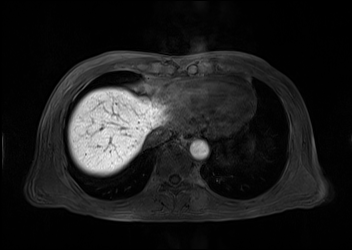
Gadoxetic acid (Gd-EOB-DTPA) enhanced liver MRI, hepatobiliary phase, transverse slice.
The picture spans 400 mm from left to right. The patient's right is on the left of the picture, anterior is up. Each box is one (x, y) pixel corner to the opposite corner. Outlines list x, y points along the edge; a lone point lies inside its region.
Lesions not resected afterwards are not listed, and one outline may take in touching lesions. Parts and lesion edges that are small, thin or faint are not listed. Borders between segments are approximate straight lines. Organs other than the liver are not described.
{"segment II (left lateral section, superior)": "outline 152,102 160,104 164,108 164,110 165,111 165,118 164,119 163,122 160,124 158,124 158,120 157,119 157,117 156,116 156,114 155,113 155,110 154,109 154,107 153,106", "segment IV (left medial section)": "outline 99,89 125,90 135,95 138,98 151,101 157,120 157,125 154,128 150,129 141,122 93,91", "segment VII (right posterior section, superior)": "outline 131,143 142,143 142,144 136,153 121,167 108,173 93,173 86,170 75,161 69,147 69,146", "segment VIII (right anterior section, superior)": "outline 89,92 94,92 148,128 150,130 144,136 142,142 69,145 68,128 70,119 78,103"}